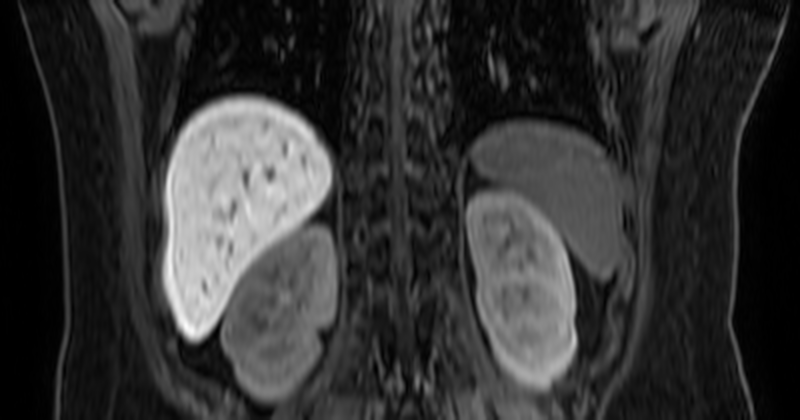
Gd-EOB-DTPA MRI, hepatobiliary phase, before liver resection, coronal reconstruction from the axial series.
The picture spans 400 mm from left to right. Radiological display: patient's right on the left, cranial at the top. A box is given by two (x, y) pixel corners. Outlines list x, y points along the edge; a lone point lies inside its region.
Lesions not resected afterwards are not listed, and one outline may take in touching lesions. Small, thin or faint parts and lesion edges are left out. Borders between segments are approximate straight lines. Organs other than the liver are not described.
On this slice:
- S6: (164, 168)-(331, 339)
- S7: (170, 96)-(329, 167)
No lesion that was later resected is cut by this slice.